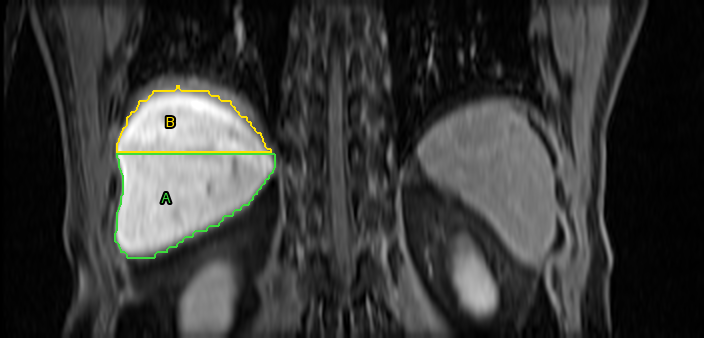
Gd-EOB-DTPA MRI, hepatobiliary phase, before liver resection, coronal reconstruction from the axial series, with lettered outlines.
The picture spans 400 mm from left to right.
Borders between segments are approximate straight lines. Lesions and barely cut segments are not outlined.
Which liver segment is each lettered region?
A: segment VI
B: segment VII